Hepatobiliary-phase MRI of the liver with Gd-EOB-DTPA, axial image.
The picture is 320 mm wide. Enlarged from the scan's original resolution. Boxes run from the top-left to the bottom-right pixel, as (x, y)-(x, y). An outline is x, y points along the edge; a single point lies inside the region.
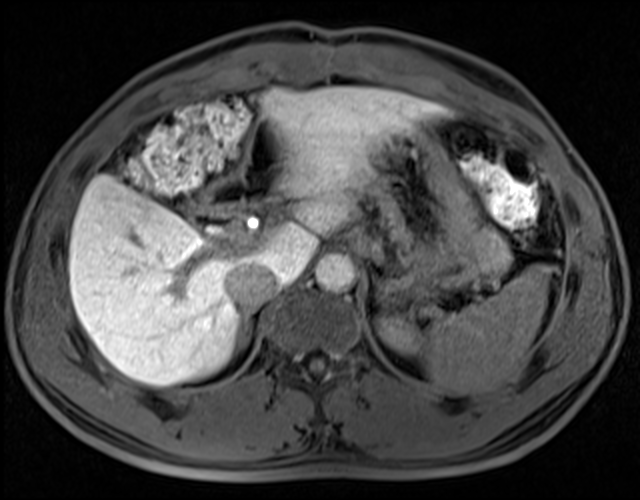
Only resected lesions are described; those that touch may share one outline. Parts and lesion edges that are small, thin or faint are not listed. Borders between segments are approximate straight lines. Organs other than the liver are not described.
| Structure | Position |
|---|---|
| Couinaud segment I | outline (290, 222) (301, 224) (313, 232) (317, 245) (299, 275) (282, 283) (267, 267) (252, 261) (252, 256) (263, 250) (270, 238) |
| Couinaud segment III | outline (332, 86) (401, 92) (431, 102) (441, 111) (416, 119) (372, 143) (361, 171) (345, 188) (345, 215) (329, 229) (314, 233) (300, 223) (304, 198) (288, 185) (288, 148) (274, 122) (264, 113) (262, 98) (274, 88) (309, 92) |
| Couinaud segment VII | outline (74, 228) (223, 272) (223, 291) (235, 312) (233, 345) (227, 359) (205, 375) (165, 385) (136, 379) (118, 369) (84, 327) (72, 299) (70, 246) |
| Couinaud segment VIII | outline (96, 176) (109, 176) (181, 218) (199, 236) (199, 245) (212, 258) (227, 262) (229, 269) (224, 273) (74, 227) (82, 196) |